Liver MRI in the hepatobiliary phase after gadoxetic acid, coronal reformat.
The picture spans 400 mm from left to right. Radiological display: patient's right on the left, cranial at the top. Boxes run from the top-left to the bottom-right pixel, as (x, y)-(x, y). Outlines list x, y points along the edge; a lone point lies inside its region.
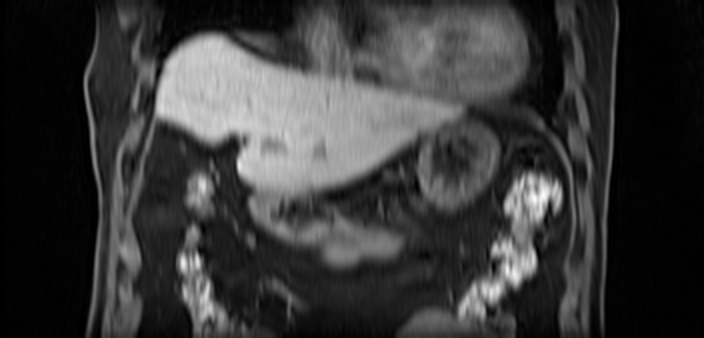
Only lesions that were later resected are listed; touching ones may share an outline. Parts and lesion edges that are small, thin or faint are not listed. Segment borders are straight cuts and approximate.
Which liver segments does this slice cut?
Segments II, III and IV.
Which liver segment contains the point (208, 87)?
Segment IV (left medial section).